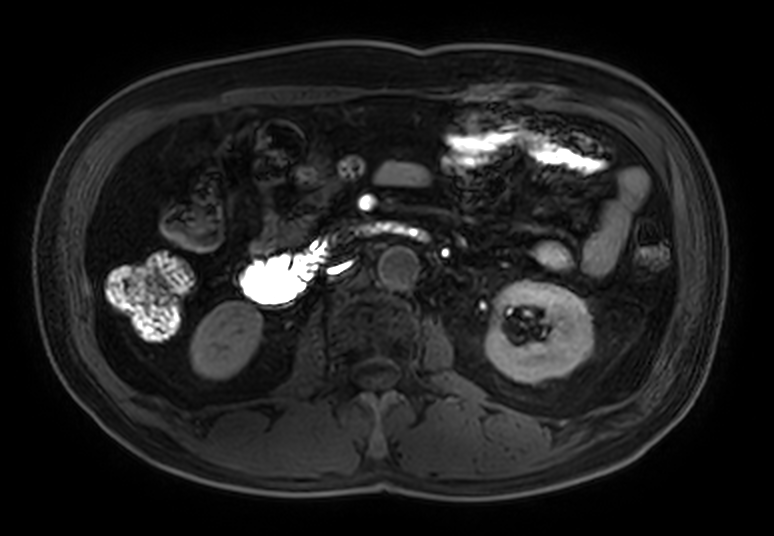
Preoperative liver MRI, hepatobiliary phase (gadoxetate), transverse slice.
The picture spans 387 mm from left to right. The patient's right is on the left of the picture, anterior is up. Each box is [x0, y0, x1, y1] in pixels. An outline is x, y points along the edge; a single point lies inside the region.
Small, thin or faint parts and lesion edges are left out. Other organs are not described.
Findings:
- Right back muscle group (paraspinal): [206, 402, 369, 473]
- Left back muscle group (paraspinal): [386, 400, 549, 473]